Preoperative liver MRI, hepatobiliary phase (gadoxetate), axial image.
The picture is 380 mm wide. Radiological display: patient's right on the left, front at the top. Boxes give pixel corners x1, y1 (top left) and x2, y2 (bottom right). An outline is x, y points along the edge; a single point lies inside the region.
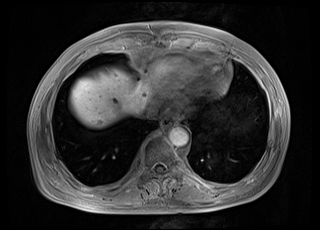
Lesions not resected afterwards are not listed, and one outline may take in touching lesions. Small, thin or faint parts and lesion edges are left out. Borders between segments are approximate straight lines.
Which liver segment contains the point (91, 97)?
Segment VIII.
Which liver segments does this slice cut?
Segments IV, VII and VIII.
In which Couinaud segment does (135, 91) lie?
Segment IV.